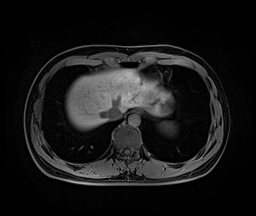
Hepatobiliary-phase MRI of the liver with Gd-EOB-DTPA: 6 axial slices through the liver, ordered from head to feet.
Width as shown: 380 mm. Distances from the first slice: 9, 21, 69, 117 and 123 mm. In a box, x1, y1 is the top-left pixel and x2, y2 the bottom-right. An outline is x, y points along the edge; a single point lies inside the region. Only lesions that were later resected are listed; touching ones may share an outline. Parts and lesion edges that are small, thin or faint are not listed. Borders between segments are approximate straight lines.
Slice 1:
Cuts segments 1, 2, 4, 7 and 8. Hepatic lesion at x1=139 y1=82 x2=142 y2=85, lying in segment 2, longest diameter 6 mm here, hypointense relative to the liver.
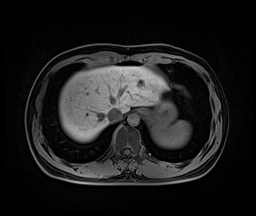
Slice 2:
Cuts segments 1, 2, 4, 7 and 8. Hepatic lesion at x1=137 y1=80 x2=144 y2=87, lying in segment 2, 14 mm across on this slice, hypointense to the surrounding liver.
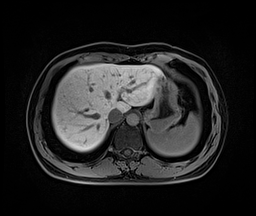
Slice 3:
Cuts segments 1, 2, 4, 7 and 8.
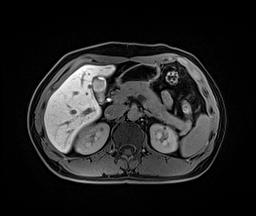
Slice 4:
Cuts segments 4, 5 and 6.
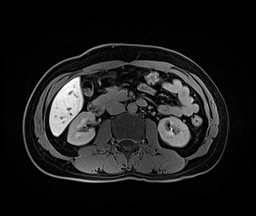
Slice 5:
Cuts segments 5 and 6.
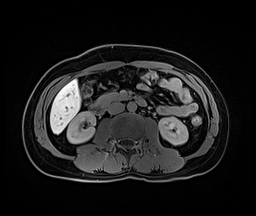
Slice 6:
Cuts the liver.
Overall: hepatic lesion in segment 2, up to 14 mm across; later resected. Pathology result on record: hepatocellular carcinoma following interventional therapy. Pathology of the surrounding liver: fibrosis or cirrhosis.